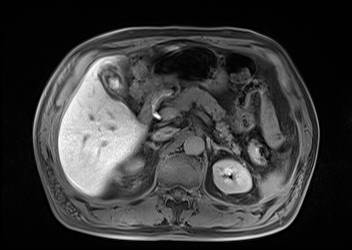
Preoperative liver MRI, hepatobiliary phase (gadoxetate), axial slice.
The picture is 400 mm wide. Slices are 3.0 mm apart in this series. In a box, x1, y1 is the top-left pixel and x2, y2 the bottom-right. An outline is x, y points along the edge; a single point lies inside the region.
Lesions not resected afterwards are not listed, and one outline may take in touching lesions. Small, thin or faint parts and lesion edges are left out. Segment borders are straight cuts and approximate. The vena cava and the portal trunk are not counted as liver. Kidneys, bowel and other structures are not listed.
Findings:
- Liver: x1=58 y1=58 x2=141 y2=194
- Spleen: x1=260 y1=173 x2=281 y2=194
- Right paraspinal muscle group (erector spinae): x1=92 y1=201 x2=171 y2=225
- Left paraspinal muscle group (erector spinae): x1=178 y1=203 x2=259 y2=228
This slice passes through no resected lesion.